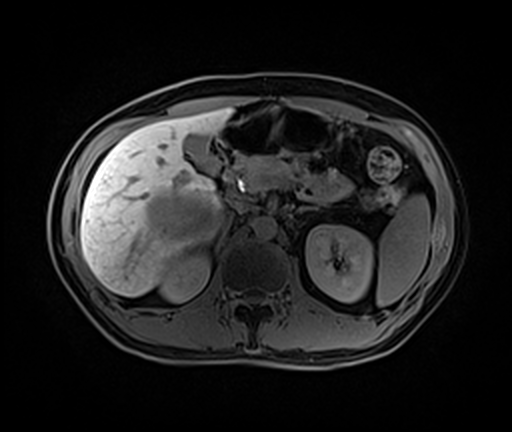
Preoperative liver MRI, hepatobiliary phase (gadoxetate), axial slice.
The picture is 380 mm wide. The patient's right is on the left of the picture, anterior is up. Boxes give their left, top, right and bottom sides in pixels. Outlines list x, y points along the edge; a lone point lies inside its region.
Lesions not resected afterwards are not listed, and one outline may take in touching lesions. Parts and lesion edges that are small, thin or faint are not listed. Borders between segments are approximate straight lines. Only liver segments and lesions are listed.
Segment IV (left medial section) lies at left=182, top=108, right=231, bottom=133. Segment V (right anterior section, inferior) is seen at outline (180, 118) (187, 132) (181, 142) (183, 159) (196, 174) (211, 180) (213, 195) (219, 202) (217, 215) (86, 197) (100, 164) (126, 136) (156, 122). Segment VI (right posterior section, inferior) lies at left=82, top=198, right=217, bottom=295. The hepatic lesion lies at left=146, top=186, right=215, bottom=241, located in segments V and VI, 54 mm across on this slice, hypointense relative to the liver.